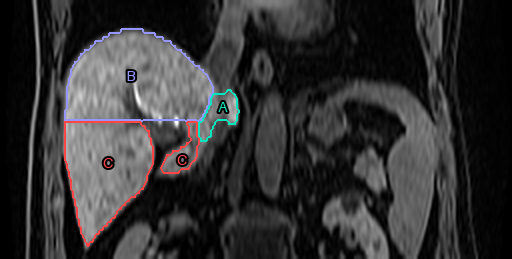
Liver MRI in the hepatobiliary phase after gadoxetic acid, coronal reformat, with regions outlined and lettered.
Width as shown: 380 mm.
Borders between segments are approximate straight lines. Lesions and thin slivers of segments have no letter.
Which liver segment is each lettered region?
A: segment 1
B: segment 8
C: segment 5